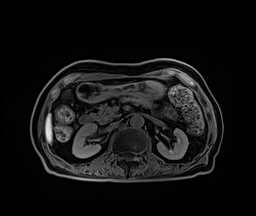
Hepatobiliary-phase MRI of the liver with Gd-EOB-DTPA, axial image.
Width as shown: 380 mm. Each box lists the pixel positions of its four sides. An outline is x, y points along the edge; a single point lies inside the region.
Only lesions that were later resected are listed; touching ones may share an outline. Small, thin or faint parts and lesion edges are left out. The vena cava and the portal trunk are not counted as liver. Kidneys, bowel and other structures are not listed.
Findings:
- Liver: left=46, top=115, right=51, bottom=141
- Right paraspinal muscle group (erector spinae): left=79, top=157, right=123, bottom=175
- Left paraspinal muscle group (erector spinae): left=133, top=161, right=178, bottom=175
No lesion that was later resected is cut by this slice.